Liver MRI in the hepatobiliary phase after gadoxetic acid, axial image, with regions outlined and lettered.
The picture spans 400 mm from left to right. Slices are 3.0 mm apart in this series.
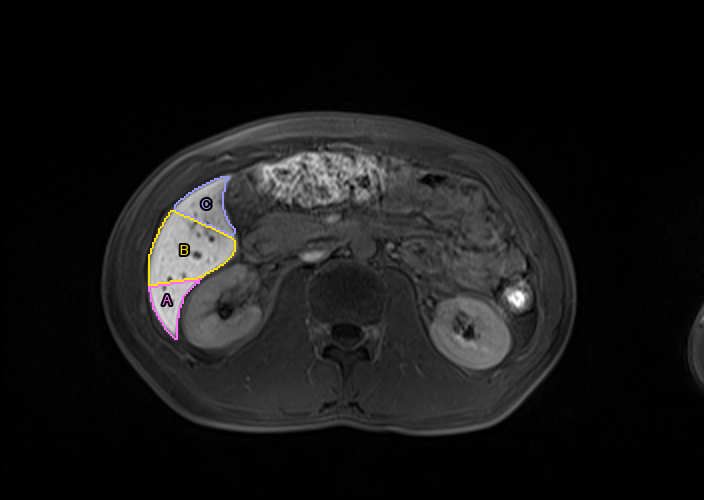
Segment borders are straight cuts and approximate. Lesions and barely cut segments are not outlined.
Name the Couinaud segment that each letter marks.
A: Couinaud segment VI
B: Couinaud segment V
C: Couinaud segment IV